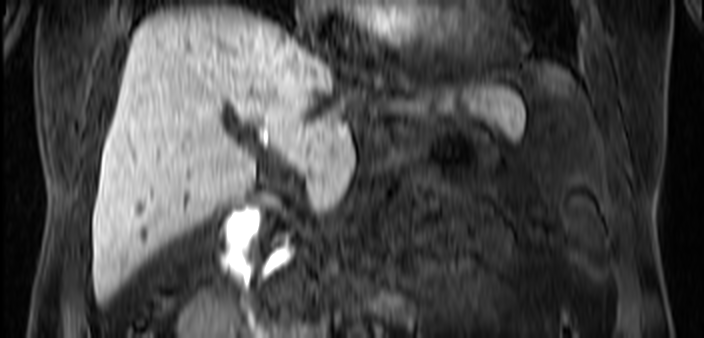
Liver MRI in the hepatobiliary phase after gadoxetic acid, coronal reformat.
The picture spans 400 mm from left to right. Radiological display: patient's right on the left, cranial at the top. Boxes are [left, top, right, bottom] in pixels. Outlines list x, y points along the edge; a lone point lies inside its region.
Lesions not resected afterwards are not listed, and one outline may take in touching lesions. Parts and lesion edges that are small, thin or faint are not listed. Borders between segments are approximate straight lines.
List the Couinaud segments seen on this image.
Segments 1, 2, 4, 5 and 8.
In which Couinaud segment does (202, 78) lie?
Segment 8.
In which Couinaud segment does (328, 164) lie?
Segment 1.